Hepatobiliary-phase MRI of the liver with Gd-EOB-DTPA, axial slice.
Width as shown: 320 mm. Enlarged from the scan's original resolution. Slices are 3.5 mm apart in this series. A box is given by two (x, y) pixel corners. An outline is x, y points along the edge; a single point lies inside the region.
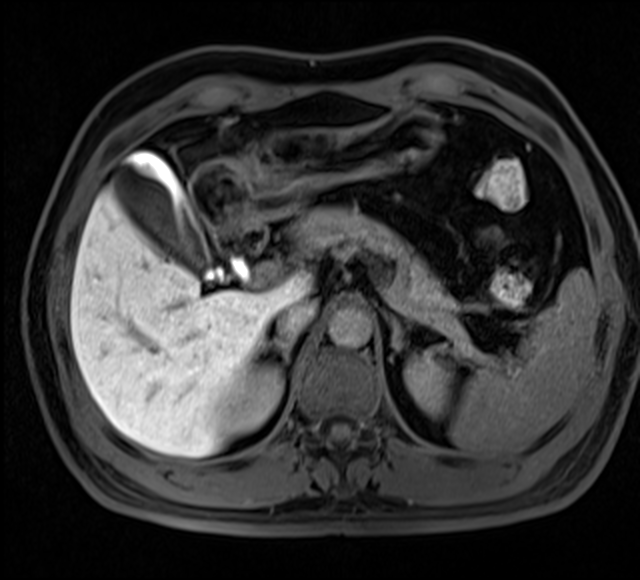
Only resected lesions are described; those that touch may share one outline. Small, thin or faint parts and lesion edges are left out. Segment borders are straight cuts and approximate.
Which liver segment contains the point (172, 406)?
Segment VI.
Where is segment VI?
Outline (252, 340) (257, 343) (219, 402) (215, 424) (217, 447) (207, 455) (164, 453) (132, 439) (108, 419) (86, 383) (88, 378).
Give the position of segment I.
Outline (294, 276) (303, 276) (307, 280) (307, 291) (297, 301) (281, 309) (276, 309) (272, 305) (268, 294) (272, 290) (279, 288) (282, 284) (285, 284).
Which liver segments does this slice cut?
Segments I, V and VI.
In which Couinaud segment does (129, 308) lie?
Segment V.